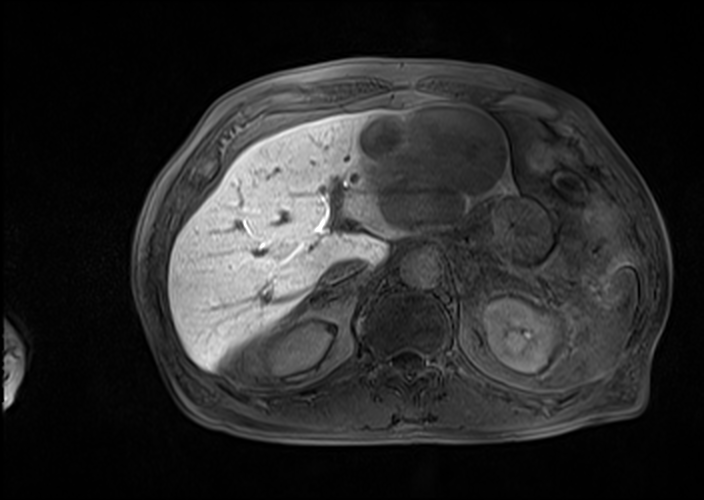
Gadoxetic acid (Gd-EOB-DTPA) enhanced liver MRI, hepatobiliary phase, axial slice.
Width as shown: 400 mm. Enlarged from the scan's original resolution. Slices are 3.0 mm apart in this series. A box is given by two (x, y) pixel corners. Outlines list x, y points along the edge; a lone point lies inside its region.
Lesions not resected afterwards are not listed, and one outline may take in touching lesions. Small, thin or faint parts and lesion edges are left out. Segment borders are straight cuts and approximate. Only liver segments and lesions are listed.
{"segment I": "outline (340, 232) (373, 234) (385, 242) (387, 255) (377, 265) (370, 265) (361, 259) (342, 259) (339, 263) (334, 263) (328, 253) (328, 242)", "segment II": "outline (438, 102) (469, 104) (487, 112) (503, 128) (511, 146) (511, 177) (519, 193) (490, 197) (459, 225) (435, 235) (382, 239) (344, 213) (342, 182) (346, 178) (334, 118) (370, 108) (415, 108)", "segment IV": "outline (330, 118) (335, 122) (345, 179) (327, 188) (329, 219) (318, 231) (236, 164) (246, 150) (270, 136)", "segment VII": "outline (330, 262) (333, 265) (311, 284) (297, 303) (275, 323) (252, 335) (237, 349) (230, 349) (215, 367) (204, 369) (190, 357) (170, 311) (170, 268)", "segment VIII": "outline (232, 164) (327, 238) (331, 261) (170, 267) (170, 254) (178, 234) (214, 193)", "focal liver lesion": "outline (424, 106) (465, 106) (489, 118) (505, 138) (507, 161) (503, 179) (487, 195) (474, 197) (465, 215) (453, 223) (419, 229) (392, 229) (384, 223) (376, 205) (358, 155) (356, 138) (360, 128) (382, 112) (407, 116); in segment II; 85 mm across on this slice; hypointense to the surrounding liver"}